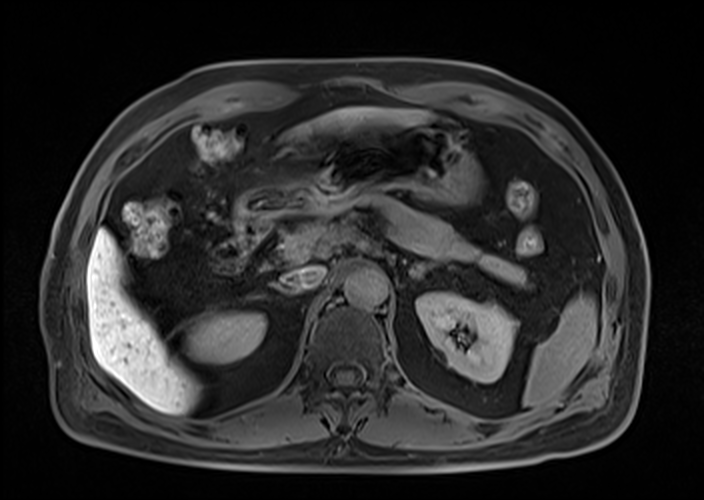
Gadoxetic acid (Gd-EOB-DTPA) enhanced liver MRI, hepatobiliary phase, transverse slice.
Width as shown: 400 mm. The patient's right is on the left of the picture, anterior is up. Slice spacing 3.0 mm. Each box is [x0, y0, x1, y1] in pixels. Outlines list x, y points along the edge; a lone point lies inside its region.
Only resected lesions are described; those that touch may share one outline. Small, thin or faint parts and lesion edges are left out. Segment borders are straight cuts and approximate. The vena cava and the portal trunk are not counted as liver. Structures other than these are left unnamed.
Liver: outline 98,228 109,236 119,252 123,293 155,324 171,361 193,376 199,389 203,390 197,405 187,413 174,415 148,407 94,361 88,339 86,270. The spleen occupies [528, 300, 593, 399]. Right paraspinal musculature: [216, 396, 337, 445]. Left paraspinal musculature: [352, 394, 473, 445].